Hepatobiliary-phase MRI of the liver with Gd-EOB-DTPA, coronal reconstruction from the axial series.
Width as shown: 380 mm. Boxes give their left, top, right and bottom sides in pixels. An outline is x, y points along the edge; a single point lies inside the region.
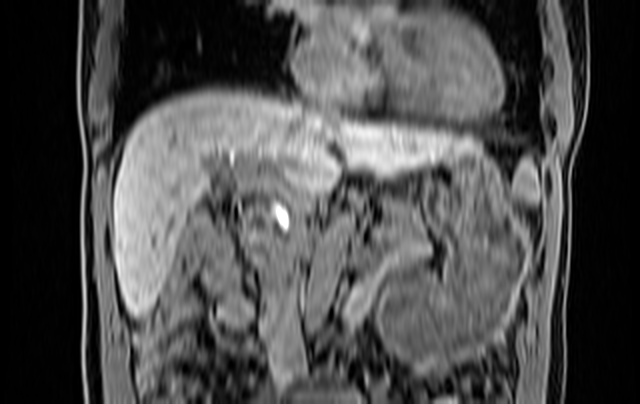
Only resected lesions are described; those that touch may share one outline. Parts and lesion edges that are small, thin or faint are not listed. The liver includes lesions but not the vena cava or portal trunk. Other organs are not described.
On this slice:
- Liver: outline (207, 91) (238, 91) (329, 121) (424, 121) (445, 131) (468, 131) (483, 145) (428, 161) (392, 181) (377, 181) (342, 166) (328, 196) (301, 196) (280, 170) (283, 161) (204, 166) (211, 180) (203, 200) (193, 203) (151, 311) (131, 317) (122, 301) (112, 246) (122, 147) (149, 111)
- Spleen: left=514, top=157, right=539, bottom=206